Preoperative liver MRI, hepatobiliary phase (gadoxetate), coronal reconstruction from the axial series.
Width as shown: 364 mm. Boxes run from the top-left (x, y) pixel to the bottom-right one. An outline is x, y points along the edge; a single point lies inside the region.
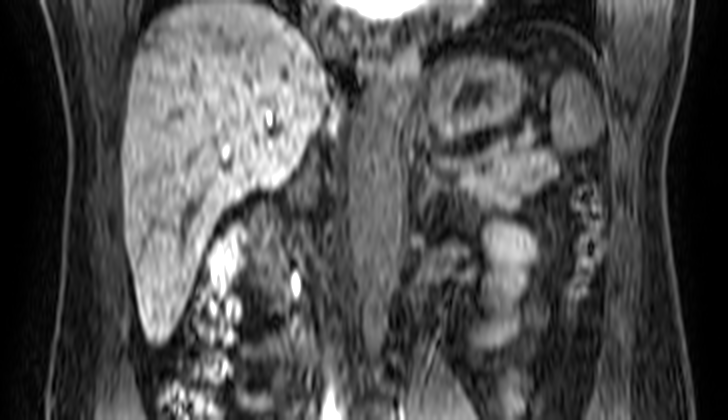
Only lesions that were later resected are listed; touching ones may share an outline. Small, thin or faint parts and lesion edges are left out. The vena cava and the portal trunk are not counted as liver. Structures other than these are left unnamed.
Anatomy and findings:
- Liver: (122, 0) to (325, 343)
- Spleen: (554, 72) to (601, 143)
This slice passes through no resected lesion.